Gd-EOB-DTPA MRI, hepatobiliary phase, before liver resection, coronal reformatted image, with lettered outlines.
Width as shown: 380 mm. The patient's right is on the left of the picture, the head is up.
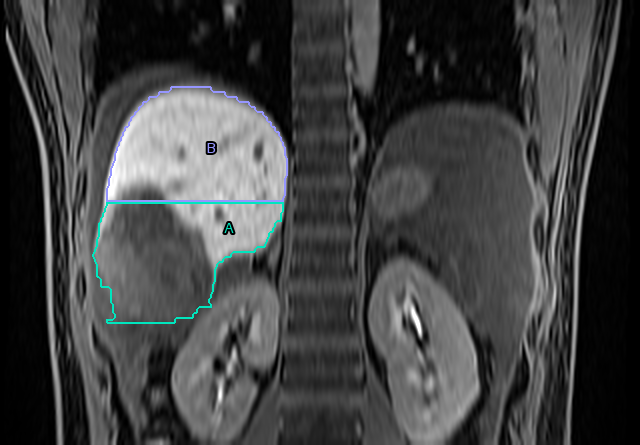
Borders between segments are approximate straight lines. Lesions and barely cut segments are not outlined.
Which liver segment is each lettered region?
A: S6
B: S7